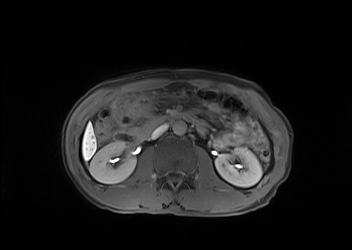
Gd-EOB-DTPA MRI, hepatobiliary phase, before liver resection, axial image.
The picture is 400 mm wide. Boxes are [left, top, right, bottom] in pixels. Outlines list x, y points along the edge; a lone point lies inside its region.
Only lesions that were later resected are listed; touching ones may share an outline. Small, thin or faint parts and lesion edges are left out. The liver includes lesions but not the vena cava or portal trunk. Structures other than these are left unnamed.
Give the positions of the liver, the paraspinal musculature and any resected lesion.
Liver: outline 89,121 90,121 93,128 93,133 96,141 96,149 88,160 84,160 82,156 82,143 85,130. The right paraspinal musculature is seen at (146, 195). The left paraspinal musculature occupies outline 197,185 206,187 213,191 238,192 245,196 245,200 240,204 224,209 189,209 181,205 179,202 179,194 181,191 193,191.
No resected lesion lies on this slice.